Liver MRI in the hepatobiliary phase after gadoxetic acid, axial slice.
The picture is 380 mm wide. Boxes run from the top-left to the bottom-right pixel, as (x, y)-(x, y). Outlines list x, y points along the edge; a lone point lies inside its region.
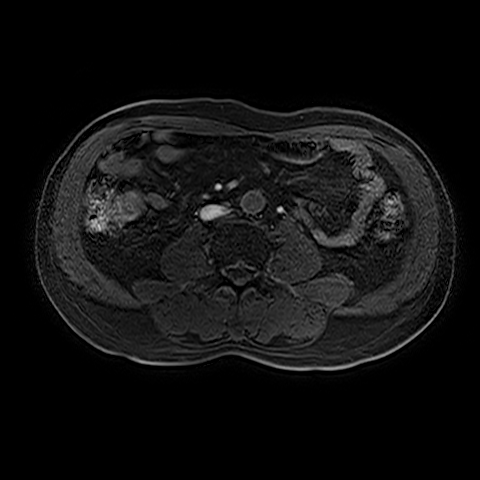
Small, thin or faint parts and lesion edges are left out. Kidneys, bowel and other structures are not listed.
The right paraspinal musculature is seen at outline (190, 285) (202, 287) (212, 295) (221, 294) (231, 297) (231, 302) (235, 304) (235, 315) (227, 333) (204, 342) (198, 332) (167, 335) (157, 326) (152, 317) (153, 307) (173, 294) (187, 294) (187, 287). Left paraspinal musculature: outline (273, 289) (320, 305) (325, 310) (324, 330) (320, 336) (289, 342) (290, 339) (282, 334) (274, 336) (268, 343) (254, 338) (241, 322) (242, 302) (247, 296) (252, 296) (253, 300) (273, 299).